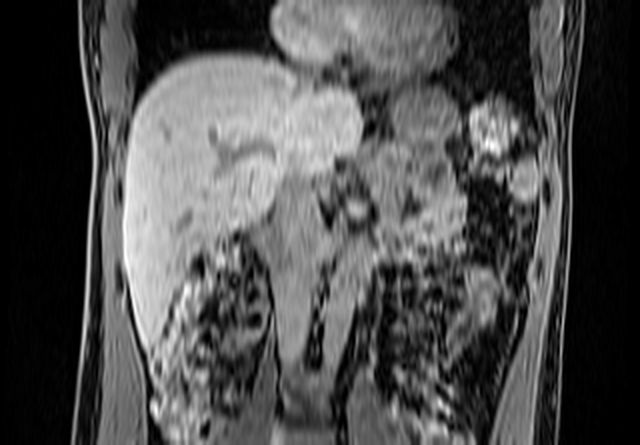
Preoperative liver MRI, hepatobiliary phase (gadoxetate), coronal reconstruction from the axial series.
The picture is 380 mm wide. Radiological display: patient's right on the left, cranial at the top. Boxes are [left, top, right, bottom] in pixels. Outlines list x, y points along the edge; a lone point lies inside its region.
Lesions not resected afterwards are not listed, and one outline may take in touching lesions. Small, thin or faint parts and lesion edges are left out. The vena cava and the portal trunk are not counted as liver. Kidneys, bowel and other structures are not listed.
{"liver": "outline 204,51 247,51 274,61 295,86 311,91 346,86 359,102 365,130 357,155 335,156 330,176 317,176 292,151 271,151 287,165 263,216 201,244 175,284 165,327 143,343 124,266 130,122 161,71", "spleen": "[514, 157, 535, 196]"}
No lesion that was later resected is cut by this slice.